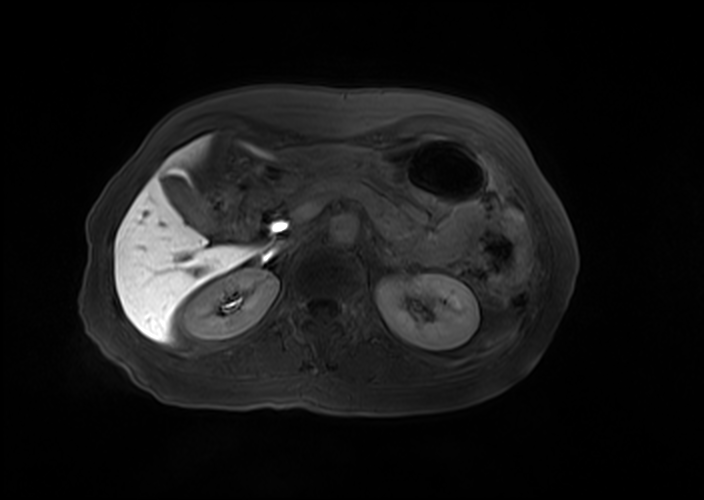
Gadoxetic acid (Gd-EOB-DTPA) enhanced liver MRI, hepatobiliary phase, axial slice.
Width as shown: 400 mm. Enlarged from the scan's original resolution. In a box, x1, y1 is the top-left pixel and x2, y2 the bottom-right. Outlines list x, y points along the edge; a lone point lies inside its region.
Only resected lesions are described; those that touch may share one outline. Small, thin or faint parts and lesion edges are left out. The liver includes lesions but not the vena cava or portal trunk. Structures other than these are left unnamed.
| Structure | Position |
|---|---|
| liver | outline 156,172 167,203 183,223 210,246 259,248 259,253 250,255 233,269 202,281 175,306 171,314 169,343 150,339 130,321 120,296 116,295 114,277 116,234 136,196 and outline 210,134 213,135 209,145 197,159 162,171 162,164 170,156 173,156 186,144 195,142 202,136 209,136 |
| right paraspinal muscle group | (270, 356) |
| left paraspinal muscle group | (367, 360) |